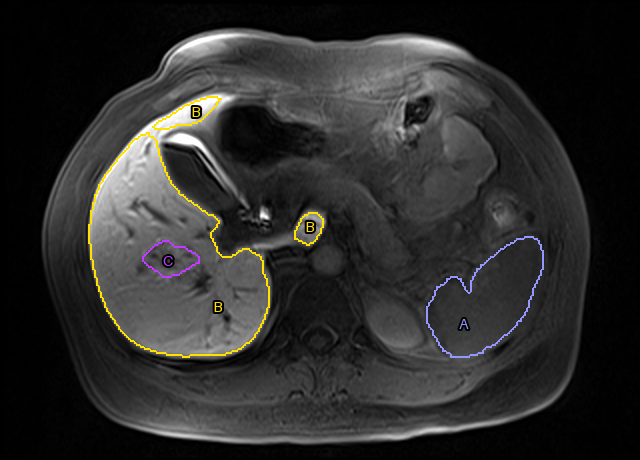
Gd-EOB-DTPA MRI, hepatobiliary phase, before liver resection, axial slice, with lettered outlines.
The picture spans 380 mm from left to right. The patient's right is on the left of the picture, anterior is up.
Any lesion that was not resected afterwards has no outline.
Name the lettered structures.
A: spleen
B: liver
C: hepatic lesion (later resected)